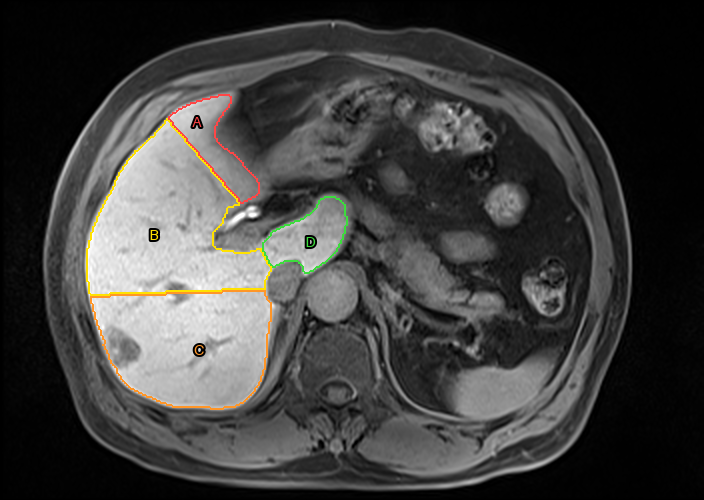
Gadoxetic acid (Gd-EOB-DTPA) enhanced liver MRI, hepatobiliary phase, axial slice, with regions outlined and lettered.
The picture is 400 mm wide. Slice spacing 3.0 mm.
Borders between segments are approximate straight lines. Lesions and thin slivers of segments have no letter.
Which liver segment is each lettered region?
A: segment IV (left medial section)
B: segment V (right anterior section, inferior)
C: segment VI (right posterior section, inferior)
D: segment I (caudate lobe)